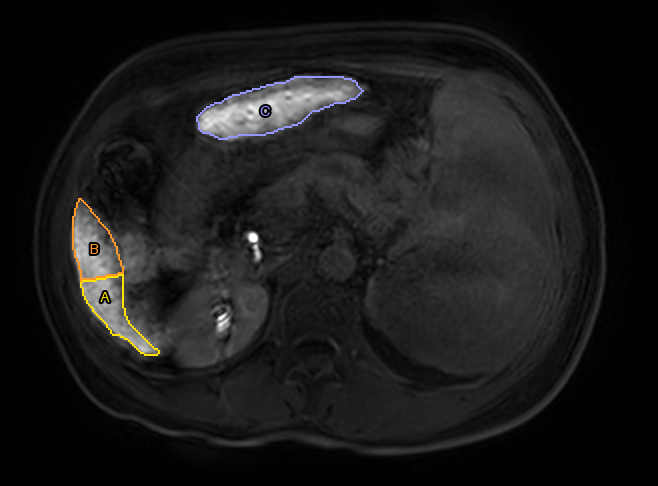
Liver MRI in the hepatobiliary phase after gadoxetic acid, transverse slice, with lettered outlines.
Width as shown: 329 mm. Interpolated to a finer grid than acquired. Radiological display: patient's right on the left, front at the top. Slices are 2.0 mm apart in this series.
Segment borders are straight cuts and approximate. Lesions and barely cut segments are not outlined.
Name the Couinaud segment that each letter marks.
A: segment VI (right posterior section, inferior)
B: segment V (right anterior section, inferior)
C: segment III (left lateral section, inferior)